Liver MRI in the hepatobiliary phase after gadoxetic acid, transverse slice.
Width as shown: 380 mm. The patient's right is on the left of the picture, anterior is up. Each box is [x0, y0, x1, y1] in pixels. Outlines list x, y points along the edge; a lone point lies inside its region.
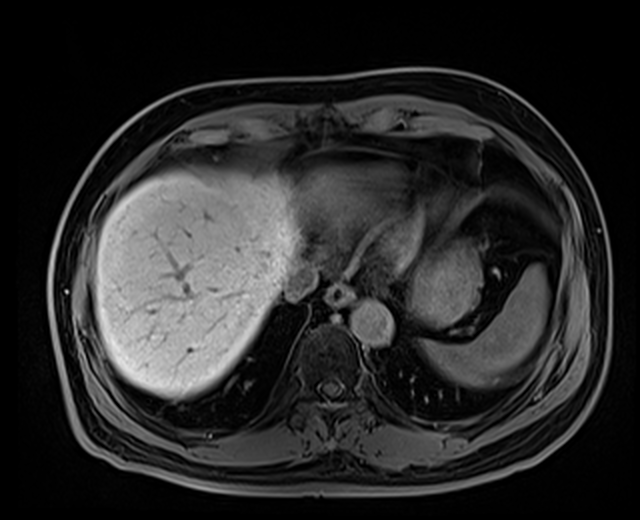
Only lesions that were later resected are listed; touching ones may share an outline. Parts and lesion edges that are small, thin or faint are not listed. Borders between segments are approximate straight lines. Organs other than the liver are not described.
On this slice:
- Segment IV: outline 172,172 187,172 200,178 214,174 277,178 287,192 293,224 293,253 283,279 278,283 120,205 140,184
- Segment VII: outline 262,306 267,306 267,309 239,355 217,379 193,393 162,395 136,385 120,371 110,355 110,350 120,346
- Segment VIII: outline 118,206 277,282 279,287 269,305 108,349 98,317 98,250 106,220
No lesion that was later resected is cut by this slice.